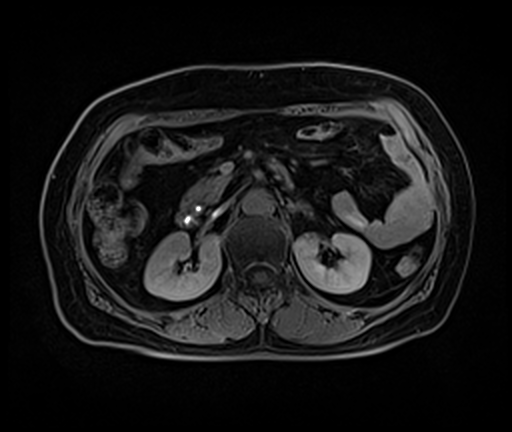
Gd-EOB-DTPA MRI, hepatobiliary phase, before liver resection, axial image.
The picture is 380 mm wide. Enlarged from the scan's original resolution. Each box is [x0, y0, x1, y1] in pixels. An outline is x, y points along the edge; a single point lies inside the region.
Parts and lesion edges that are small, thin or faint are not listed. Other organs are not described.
{"right paraspinal musculature": "outline 216,302 229,302 234,308 239,308 239,311 251,320 251,331 239,339 226,337 219,343 188,341 174,337 166,331 166,326 172,322 193,320 196,316 203,316", "left paraspinal musculature": "outline 272,294 283,298 280,308 289,308 290,296 295,294 320,314 325,312 334,318 345,316 350,320 361,320 361,327 347,337 321,343 286,337 272,325 276,308 264,309 266,298"}